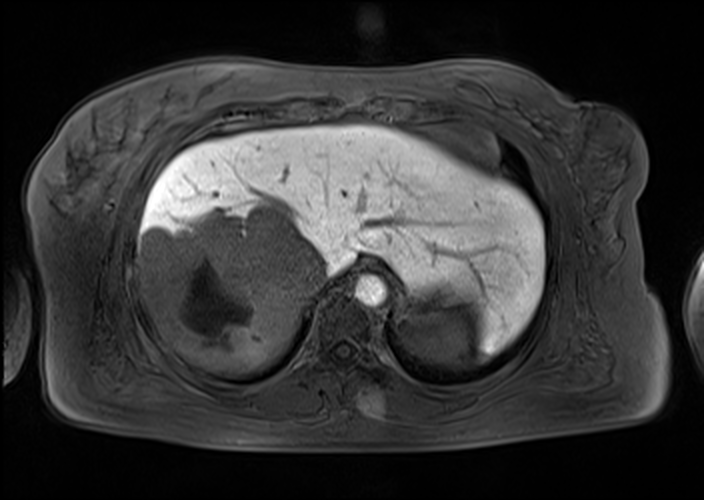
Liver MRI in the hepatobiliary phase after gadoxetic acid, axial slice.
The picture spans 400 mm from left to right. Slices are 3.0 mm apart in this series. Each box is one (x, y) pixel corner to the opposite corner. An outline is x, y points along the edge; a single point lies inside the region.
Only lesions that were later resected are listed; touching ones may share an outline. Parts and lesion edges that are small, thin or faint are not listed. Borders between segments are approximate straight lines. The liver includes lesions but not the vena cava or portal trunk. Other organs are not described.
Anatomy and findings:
- Liver: (134, 120) to (547, 369)
- Spleen: (404, 312) to (469, 359)
- Lesion: (134, 208) to (319, 365); in S7, extending into S8; measuring 103 mm on this slice; hypointense to the surrounding liver